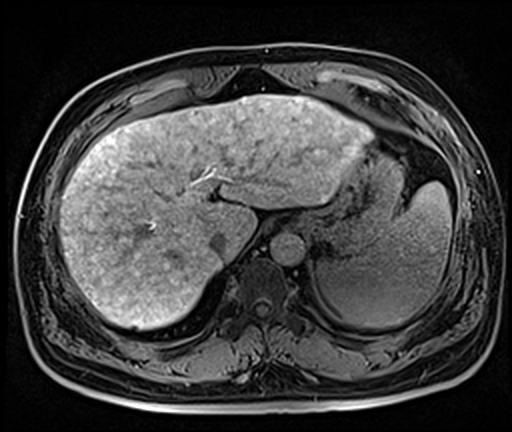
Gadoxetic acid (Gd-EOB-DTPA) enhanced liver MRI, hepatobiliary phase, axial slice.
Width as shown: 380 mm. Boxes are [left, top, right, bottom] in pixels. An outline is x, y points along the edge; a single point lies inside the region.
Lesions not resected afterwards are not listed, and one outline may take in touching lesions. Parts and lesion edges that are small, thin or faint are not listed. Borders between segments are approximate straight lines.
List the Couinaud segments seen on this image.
Couinaud segments I, II, IV, VII and VIII.
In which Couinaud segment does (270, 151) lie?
Couinaud segment II.